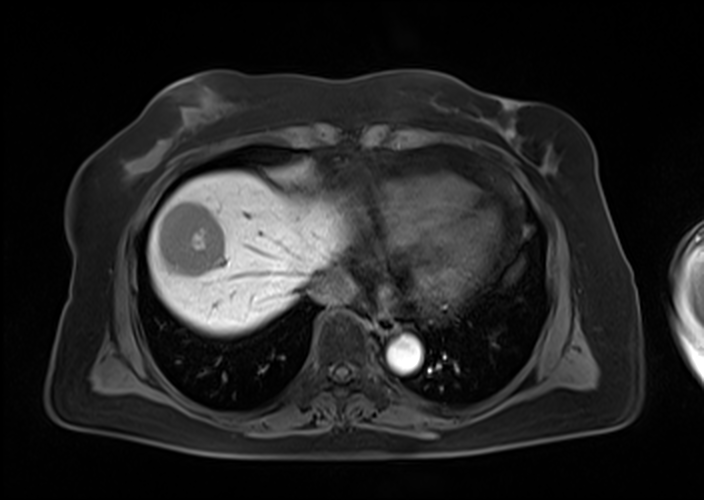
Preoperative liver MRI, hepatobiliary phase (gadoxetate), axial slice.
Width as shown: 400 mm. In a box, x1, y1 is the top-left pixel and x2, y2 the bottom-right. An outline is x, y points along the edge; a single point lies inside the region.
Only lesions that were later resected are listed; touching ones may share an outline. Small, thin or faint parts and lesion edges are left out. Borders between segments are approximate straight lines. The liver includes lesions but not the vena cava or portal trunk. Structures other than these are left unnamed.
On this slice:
- Liver: outline 224,172 249,174 272,192 298,204 325,204 341,216 345,232 341,247 305,274 305,279 289,294 291,299 285,307 259,323 237,331 212,331 174,311 162,299 150,269 152,234 174,194 196,178
- Liver lesion: outline 184,200 205,204 225,238 225,255 219,265 195,277 172,275 158,263 158,226 170,208; located in segment VIII; longest diameter 45 mm here; darker than the surrounding parenchyma